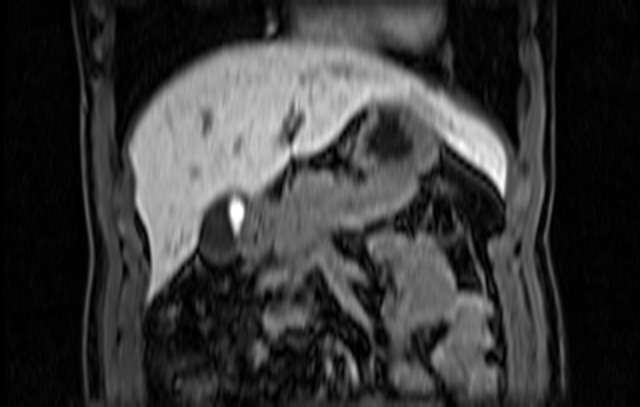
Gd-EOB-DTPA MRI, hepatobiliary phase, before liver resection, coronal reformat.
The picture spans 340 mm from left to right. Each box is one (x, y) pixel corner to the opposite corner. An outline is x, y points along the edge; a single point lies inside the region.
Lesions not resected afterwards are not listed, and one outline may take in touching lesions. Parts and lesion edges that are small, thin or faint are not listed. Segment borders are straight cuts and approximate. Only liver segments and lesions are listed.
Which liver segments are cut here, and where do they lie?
Segment II lies at (343, 78). Segment III: (313, 133) and (473, 140). Segment IV: (272, 79). Segment V is seen at (171, 198). Segment VIII lies at (193, 120).
This slice passes through no resected lesion.